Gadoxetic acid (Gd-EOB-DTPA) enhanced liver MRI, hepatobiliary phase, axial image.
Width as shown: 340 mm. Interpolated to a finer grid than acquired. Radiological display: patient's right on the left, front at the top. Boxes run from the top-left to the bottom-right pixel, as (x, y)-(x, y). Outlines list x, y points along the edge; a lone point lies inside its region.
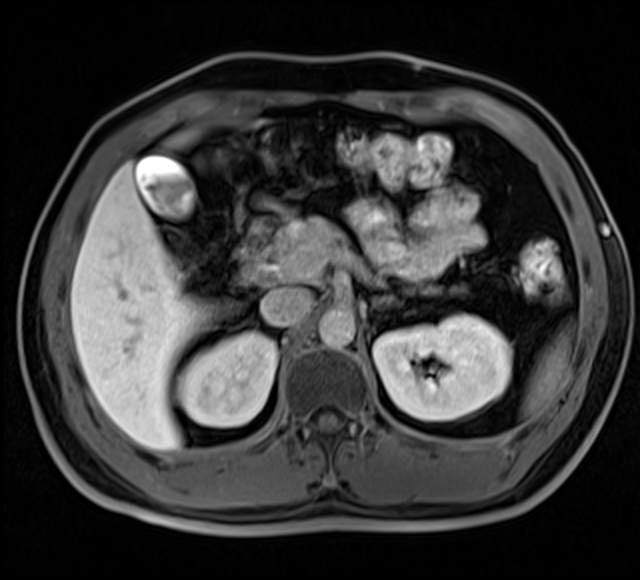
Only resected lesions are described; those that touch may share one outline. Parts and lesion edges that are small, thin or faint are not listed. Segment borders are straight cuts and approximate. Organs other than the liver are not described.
S5 lies at (121, 263). S6 is seen at (126, 352).
No resected lesion lies on this slice.